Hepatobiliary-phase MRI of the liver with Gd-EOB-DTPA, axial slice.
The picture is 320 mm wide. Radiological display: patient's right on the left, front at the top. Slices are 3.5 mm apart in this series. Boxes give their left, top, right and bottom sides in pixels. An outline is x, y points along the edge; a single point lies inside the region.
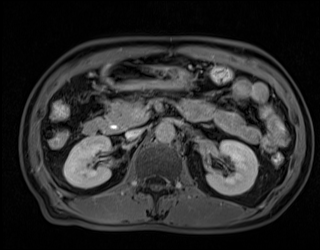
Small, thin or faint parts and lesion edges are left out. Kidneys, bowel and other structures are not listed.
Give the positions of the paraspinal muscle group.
Right paraspinal muscle group: outline (126, 194) (148, 196) (152, 199) (152, 209) (146, 212) (147, 217) (145, 219) (105, 222) (88, 218) (75, 211) (69, 204) (70, 201) (94, 200) (109, 195). The left paraspinal muscle group is seen at outline (180, 195) (200, 197) (222, 204) (237, 206) (243, 210) (243, 215) (220, 224) (206, 226) (192, 226) (190, 224) (176, 224) (165, 221) (167, 214) (160, 210) (161, 199) (177, 198).